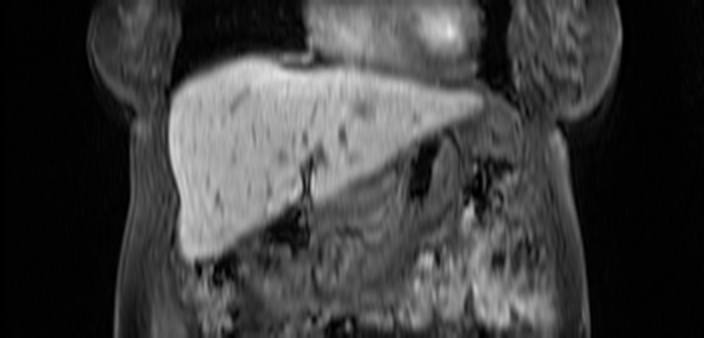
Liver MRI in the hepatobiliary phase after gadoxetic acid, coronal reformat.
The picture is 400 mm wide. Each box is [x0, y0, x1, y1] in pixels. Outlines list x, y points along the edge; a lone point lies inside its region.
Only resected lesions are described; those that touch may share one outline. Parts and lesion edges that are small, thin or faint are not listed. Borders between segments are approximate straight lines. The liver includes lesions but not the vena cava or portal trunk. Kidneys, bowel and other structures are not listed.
The liver lies at outline 235,58 274,58 287,69 321,74 380,69 415,85 474,90 477,104 440,131 415,136 372,173 350,179 348,189 323,194 322,205 310,194 312,165 303,157 298,200 275,205 217,252 187,258 184,202 170,167 172,101 189,79.
No lesion that was later resected is cut by this slice.